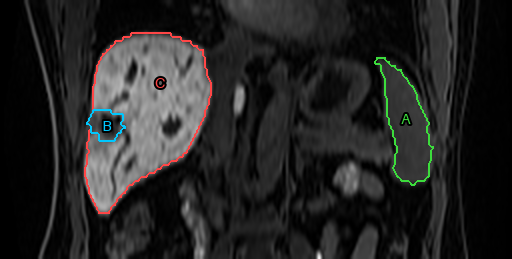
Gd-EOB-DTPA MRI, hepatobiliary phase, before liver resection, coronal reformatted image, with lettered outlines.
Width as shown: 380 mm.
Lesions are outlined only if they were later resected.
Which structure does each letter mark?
A: spleen
B: lesion (later resected)
C: liver